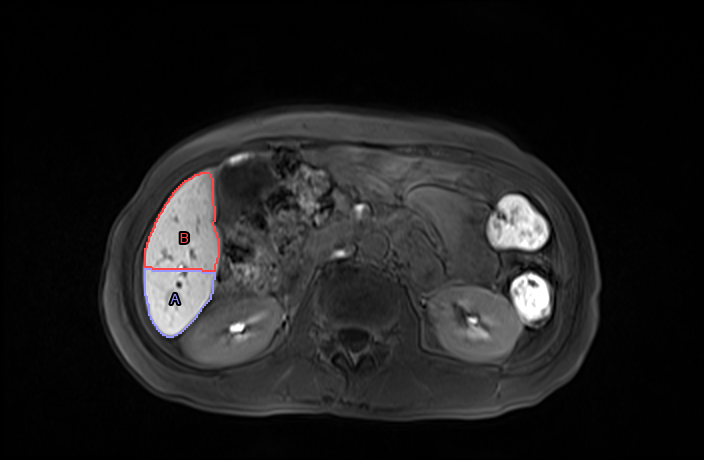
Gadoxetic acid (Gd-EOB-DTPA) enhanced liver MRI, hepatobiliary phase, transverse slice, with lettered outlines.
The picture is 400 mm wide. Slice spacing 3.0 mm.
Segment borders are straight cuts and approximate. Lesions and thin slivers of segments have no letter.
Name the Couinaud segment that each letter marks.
A: S6
B: S5